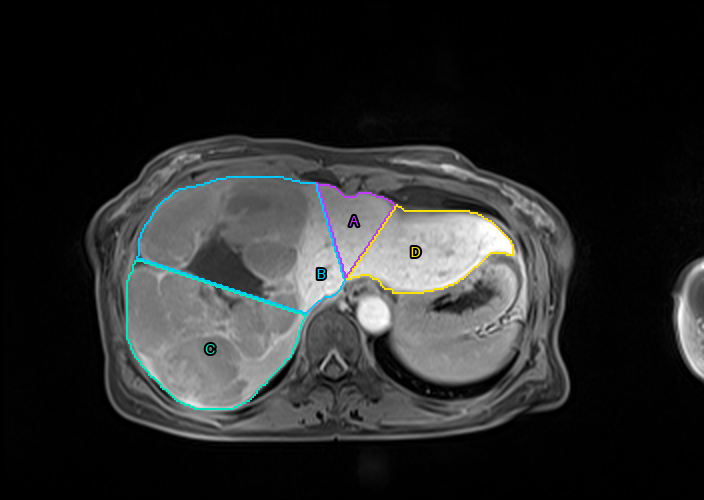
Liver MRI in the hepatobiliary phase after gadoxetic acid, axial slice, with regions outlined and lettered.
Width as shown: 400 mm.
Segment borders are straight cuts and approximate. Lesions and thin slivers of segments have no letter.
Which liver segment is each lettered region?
A: segment 4
B: segment 8
C: segment 7
D: segment 2